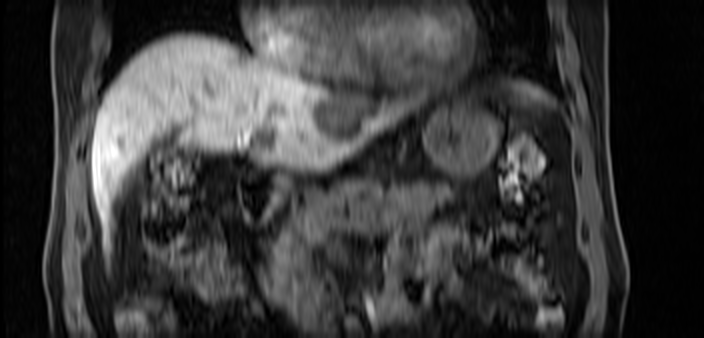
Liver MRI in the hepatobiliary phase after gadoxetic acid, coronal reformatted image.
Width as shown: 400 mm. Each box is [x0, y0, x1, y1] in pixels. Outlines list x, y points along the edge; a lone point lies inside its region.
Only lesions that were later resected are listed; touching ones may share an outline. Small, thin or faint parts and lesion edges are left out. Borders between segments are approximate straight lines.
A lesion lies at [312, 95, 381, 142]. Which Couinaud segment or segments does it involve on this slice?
Couinaud segment II.
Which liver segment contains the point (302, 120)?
Couinaud segment II.
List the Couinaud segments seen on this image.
Couinaud segments II, III, IV, V and VIII.
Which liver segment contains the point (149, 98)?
Couinaud segment VIII.
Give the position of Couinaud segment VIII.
Outline 175,32 203,33 191,43 187,54 191,114 181,122 179,141 176,136 157,136 142,153 92,152 92,128 116,75 138,48.
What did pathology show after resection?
Intrahepatic cholangiocarcinoma.